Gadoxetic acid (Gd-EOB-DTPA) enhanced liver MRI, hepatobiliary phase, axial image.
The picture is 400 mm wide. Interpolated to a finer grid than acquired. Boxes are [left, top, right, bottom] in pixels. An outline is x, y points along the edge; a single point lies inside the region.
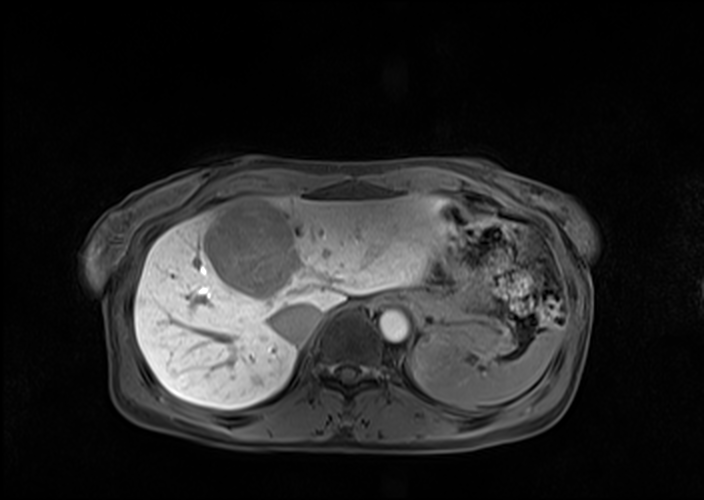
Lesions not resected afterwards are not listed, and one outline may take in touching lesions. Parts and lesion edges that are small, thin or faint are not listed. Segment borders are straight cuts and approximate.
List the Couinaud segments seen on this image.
Segments I, II, IV, VII and VIII.
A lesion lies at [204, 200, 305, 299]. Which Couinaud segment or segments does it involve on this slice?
Segment IV.
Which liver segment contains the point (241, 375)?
Segment VII (right posterior section, superior).
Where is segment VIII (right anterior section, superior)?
Outline 148,252 217,274 222,280 270,296 299,300 299,303 272,313 269,331 154,371 138,347 134,329 134,294.
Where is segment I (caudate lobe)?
Outline 316,284 329,284 330,288 337,288 345,292 347,297 345,301 338,303 335,307 330,307 327,311 320,311 311,303 300,303 302,294.
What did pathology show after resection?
Hepatocellular carcinoma.